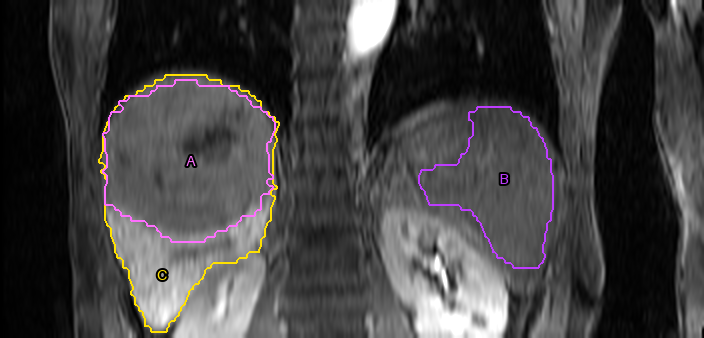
Preoperative liver MRI, hepatobiliary phase (gadoxetate), coronal reformat, with regions outlined and lettered.
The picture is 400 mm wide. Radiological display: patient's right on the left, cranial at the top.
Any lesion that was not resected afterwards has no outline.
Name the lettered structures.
A: liver lesion (later resected)
B: spleen
C: liver